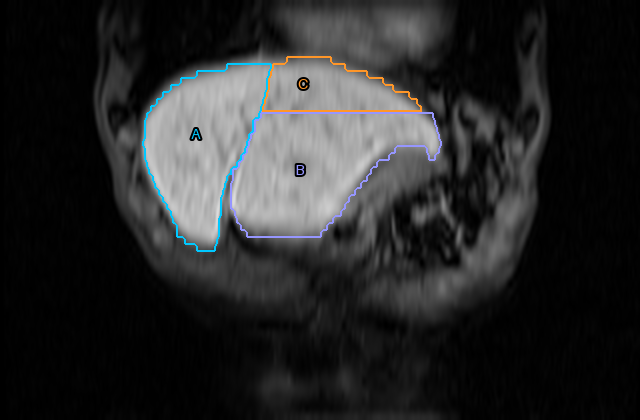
Gd-EOB-DTPA MRI, hepatobiliary phase, before liver resection, coronal reformatted image, with regions outlined and lettered.
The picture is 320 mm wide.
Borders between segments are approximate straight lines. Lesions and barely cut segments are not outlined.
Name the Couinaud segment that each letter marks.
A: Couinaud segment IV
B: Couinaud segment III
C: Couinaud segment II